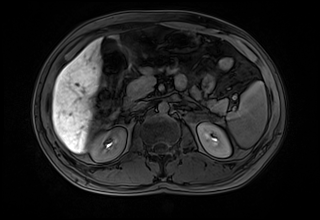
Gadoxetic acid (Gd-EOB-DTPA) enhanced liver MRI, hepatobiliary phase, axial image.
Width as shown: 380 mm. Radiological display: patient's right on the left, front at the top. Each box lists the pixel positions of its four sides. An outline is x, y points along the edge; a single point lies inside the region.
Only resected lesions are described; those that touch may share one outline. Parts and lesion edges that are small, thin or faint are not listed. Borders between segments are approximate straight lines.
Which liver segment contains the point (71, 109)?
Segment VI.
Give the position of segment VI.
left=53, top=90, right=91, bottom=152.
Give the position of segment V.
left=55, top=40, right=100, bottom=93.
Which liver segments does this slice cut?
Segments V and VI.